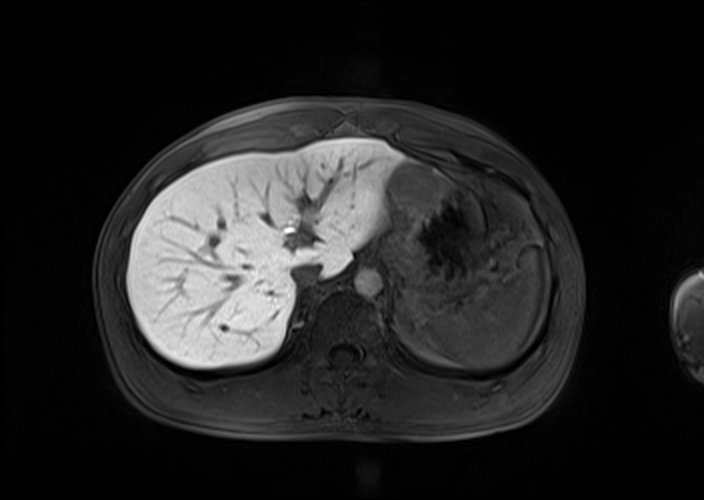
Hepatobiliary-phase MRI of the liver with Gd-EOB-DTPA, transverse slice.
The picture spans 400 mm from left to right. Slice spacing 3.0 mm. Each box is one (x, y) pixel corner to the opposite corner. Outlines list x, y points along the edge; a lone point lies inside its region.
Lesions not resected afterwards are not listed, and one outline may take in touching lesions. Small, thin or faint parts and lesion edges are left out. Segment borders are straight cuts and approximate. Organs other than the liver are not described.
Segment I (caudate lobe) lies at (294, 240) to (353, 281). Segment III (left lateral section, inferior) is seen at (308, 138) to (445, 251). Segment IV (left medial section): outline 302,148 309,152 311,243 302,243 292,249 206,164 240,152 287,152. Segment VII (right posterior section, superior) occupies (128, 272) to (295, 369). Segment VIII (right anterior section, superior) is seen at outline 204,162 295,250 293,263 297,267 291,270 291,277 128,271 132,234 152,196 173,182 176,176. The hepatic lesion lies at (386, 160) to (439, 211), lying in segment III, 32 mm across on this slice, darker than the surrounding parenchyma.